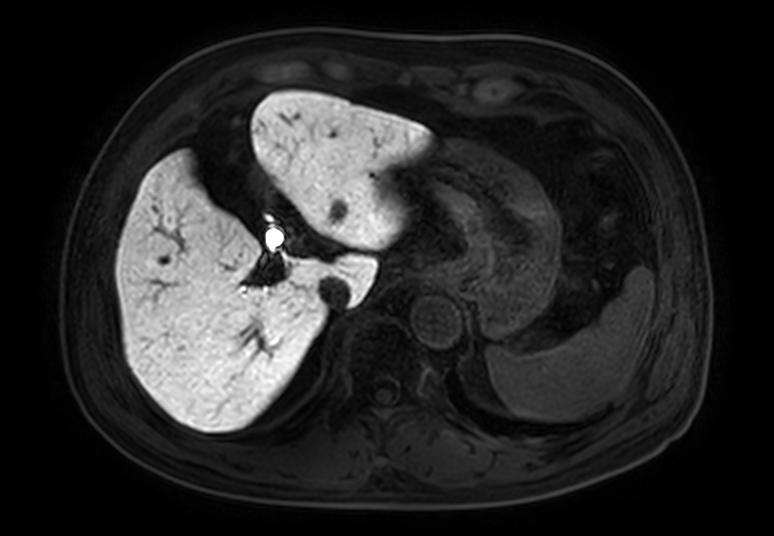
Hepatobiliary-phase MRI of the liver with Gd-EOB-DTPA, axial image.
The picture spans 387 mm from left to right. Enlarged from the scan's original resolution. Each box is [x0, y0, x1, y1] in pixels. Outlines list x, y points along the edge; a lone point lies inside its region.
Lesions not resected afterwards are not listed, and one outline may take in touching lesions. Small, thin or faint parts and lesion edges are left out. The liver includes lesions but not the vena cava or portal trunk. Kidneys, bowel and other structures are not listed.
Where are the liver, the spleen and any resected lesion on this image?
The liver occupies outline 182,152 193,154 195,177 207,197 257,238 261,253 247,274 252,286 269,292 308,260 337,262 361,254 377,262 375,281 357,301 350,301 341,279 319,282 325,313 301,361 247,421 227,429 180,421 154,401 130,371 124,345 118,254 128,218 148,176 and box [250, 90, 425, 251]. The spleen is seen at outline 640,266 651,276 651,315 639,351 613,393 569,419 512,411 490,383 488,348 545,354 569,346 600,323 606,306 620,297 626,280.
This slice passes through no resected lesion.